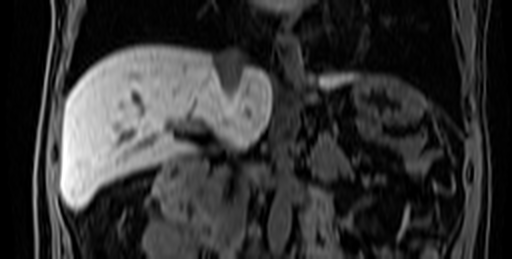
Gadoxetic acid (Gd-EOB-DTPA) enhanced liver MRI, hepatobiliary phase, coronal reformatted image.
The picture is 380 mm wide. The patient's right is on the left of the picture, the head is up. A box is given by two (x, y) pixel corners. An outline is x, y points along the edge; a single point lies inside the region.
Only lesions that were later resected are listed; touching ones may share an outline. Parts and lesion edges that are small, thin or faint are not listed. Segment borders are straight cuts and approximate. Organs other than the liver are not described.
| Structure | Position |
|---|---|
| segment 1 | outline (242, 69) (259, 69) (269, 82) (271, 94) (267, 124) (259, 136) (248, 145) (241, 145) (231, 137) (223, 137) (212, 124) (212, 118) (222, 98) (234, 91) |
| segment 2 | outline (327, 73) (346, 73) (349, 79) (342, 84) (335, 84) (332, 88) (323, 88) (320, 78) |
| segment 5 | outline (64, 121) (164, 121) (163, 128) (177, 142) (187, 142) (193, 148) (190, 153) (180, 153) (168, 161) (133, 169) (105, 181) (93, 191) (85, 205) (72, 209) (60, 184) |
| segment 8 | outline (132, 45) (179, 45) (181, 49) (201, 49) (203, 53) (209, 53) (223, 90) (223, 96) (211, 120) (204, 120) (202, 116) (197, 120) (166, 121) (64, 120) (66, 102) (88, 69) (104, 57) (110, 57) (118, 49) (130, 49) |
No lesion that was later resected is cut by this slice.